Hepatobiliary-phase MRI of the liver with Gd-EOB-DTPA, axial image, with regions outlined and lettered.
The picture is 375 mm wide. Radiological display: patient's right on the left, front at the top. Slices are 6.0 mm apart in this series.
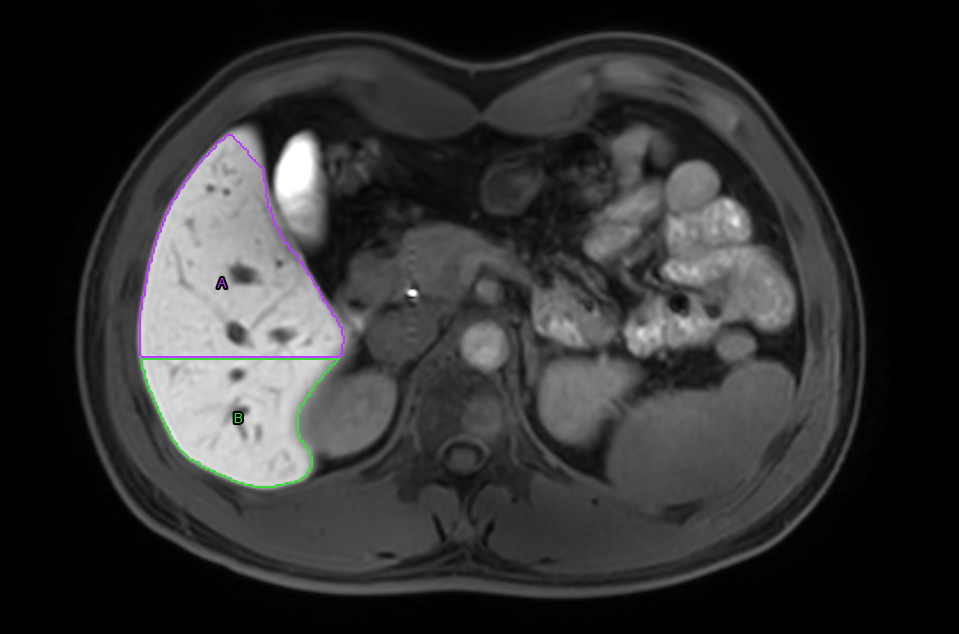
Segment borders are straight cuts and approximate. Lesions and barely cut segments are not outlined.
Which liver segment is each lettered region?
A: segment V (right anterior section, inferior)
B: segment VI (right posterior section, inferior)